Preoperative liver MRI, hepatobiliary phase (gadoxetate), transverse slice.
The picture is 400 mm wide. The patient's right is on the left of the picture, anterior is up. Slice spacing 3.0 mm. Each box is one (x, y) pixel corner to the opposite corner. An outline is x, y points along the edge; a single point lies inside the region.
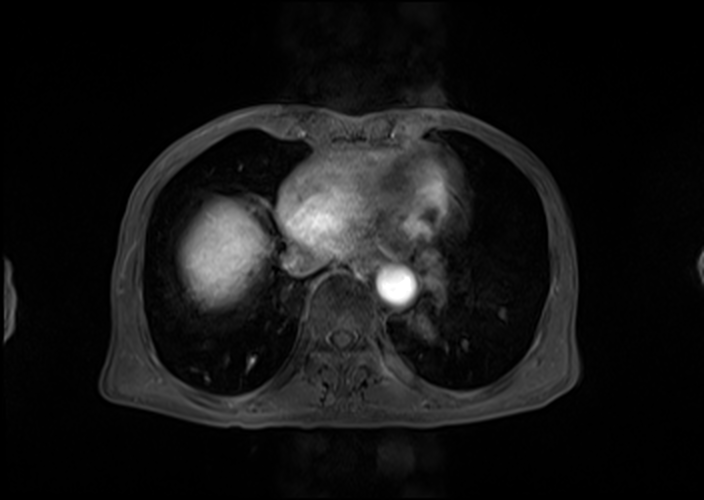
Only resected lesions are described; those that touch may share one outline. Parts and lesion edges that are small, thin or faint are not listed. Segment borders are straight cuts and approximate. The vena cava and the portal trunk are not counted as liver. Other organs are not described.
The liver lies at outline 222,200 237,202 251,214 259,226 259,241 257,257 241,283 225,297 210,299 198,291 190,277 186,267 186,242 200,216.